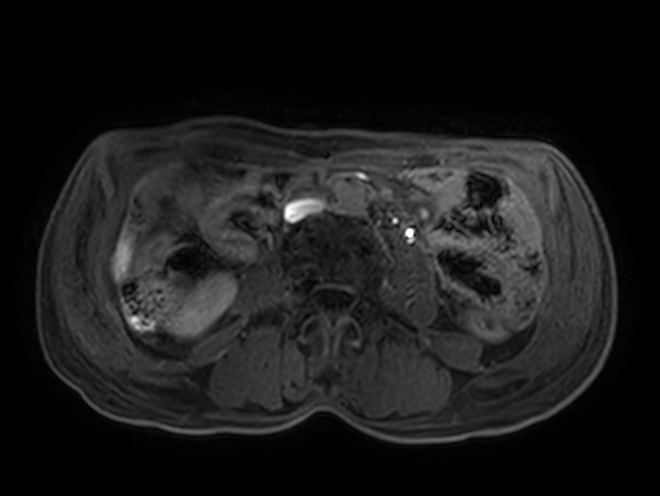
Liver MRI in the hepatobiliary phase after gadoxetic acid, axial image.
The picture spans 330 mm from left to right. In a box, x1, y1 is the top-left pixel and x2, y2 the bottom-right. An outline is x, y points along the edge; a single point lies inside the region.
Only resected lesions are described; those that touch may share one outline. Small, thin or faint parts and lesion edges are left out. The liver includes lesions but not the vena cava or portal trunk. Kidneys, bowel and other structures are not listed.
The right paraspinal muscle group (erector spinae) lies at outline 266,326 279,332 280,350 297,346 305,362 303,385 309,384 311,391 301,401 290,401 280,393 279,409 268,409 255,401 239,405 222,403 212,389 216,368. Left paraspinal muscle group (erector spinae): outline 384,342 409,342 418,360 425,358 436,372 447,372 449,397 441,407 421,413 392,411 381,417 370,417 364,411 352,381 354,362 368,350 381,356.
No resected lesion lies on this slice.